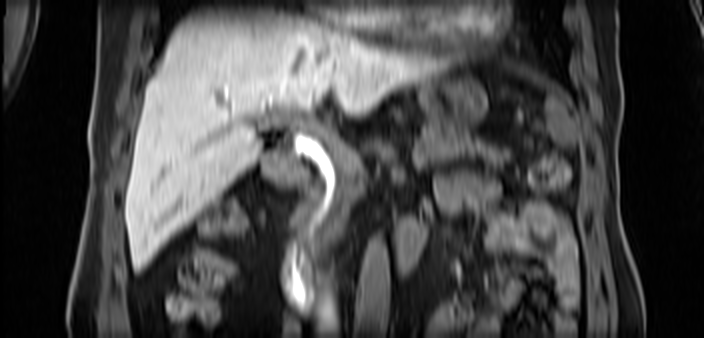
Hepatobiliary-phase MRI of the liver with Gd-EOB-DTPA, coronal reconstruction from the axial series.
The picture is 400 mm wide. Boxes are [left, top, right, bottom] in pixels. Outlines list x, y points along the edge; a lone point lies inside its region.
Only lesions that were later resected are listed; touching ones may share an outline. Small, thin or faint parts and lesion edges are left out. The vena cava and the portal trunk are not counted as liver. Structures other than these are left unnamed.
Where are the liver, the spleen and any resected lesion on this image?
The liver occupies outline 186,11 273,11 318,26 341,48 387,58 426,58 438,63 441,72 391,89 368,115 343,115 336,91 329,89 317,107 323,114 316,126 281,126 279,120 261,131 263,146 255,162 173,231 135,274 124,207 138,122 156,64. The spleen lies at [544, 100, 577, 142].
This slice passes through no resected lesion.